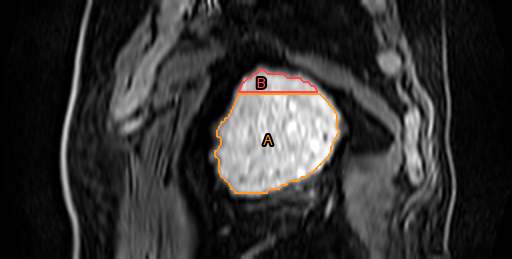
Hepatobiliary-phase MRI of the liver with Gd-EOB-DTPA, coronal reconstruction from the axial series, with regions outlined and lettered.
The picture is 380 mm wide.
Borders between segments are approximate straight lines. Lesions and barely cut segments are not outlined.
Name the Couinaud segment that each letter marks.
A: segment III
B: segment II